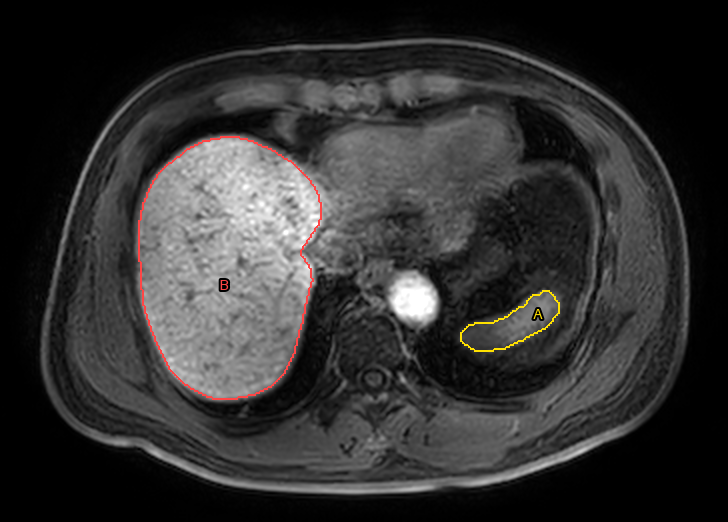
Gadoxetic acid (Gd-EOB-DTPA) enhanced liver MRI, hepatobiliary phase, transverse slice, with regions outlined and lettered.
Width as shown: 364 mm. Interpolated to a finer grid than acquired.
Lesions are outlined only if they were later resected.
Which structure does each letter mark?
A: spleen
B: liver